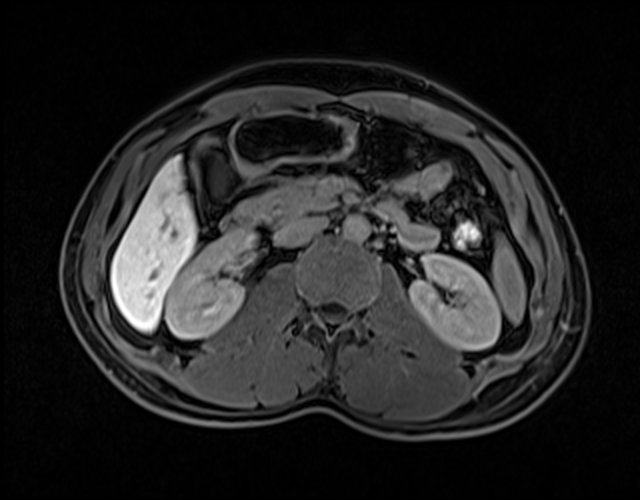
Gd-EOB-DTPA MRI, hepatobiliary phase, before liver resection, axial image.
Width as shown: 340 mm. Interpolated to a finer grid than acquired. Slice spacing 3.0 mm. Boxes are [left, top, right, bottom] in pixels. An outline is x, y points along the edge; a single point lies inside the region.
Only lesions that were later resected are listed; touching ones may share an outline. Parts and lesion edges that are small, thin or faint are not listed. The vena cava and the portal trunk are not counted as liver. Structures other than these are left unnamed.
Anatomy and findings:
- Liver: [112, 158, 195, 329]
- Spleen: [494, 232, 525, 321]
- Right paraspinal muscle group (erector spinae): [182, 336, 317, 407]
- Left paraspinal muscle group (erector spinae): [340, 348, 469, 419]
This slice passes through no resected lesion.